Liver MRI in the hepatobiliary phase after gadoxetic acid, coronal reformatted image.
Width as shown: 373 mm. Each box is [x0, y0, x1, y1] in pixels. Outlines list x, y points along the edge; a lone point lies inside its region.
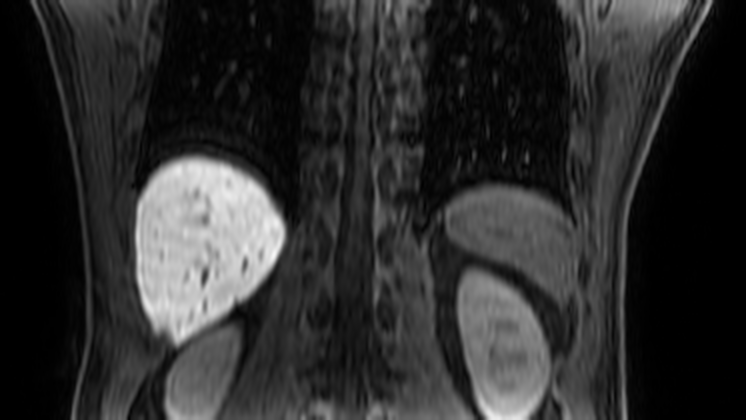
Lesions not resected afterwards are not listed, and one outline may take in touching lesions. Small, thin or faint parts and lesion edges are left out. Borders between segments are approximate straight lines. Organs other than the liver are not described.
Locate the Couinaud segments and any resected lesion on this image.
Segment VI is seen at outline 140,212 282,212 285,242 271,274 248,299 226,319 193,327 195,334 169,351 154,346 154,333 146,330 150,317 140,306 132,246. Segment VII is seen at outline 173,156 230,160 245,176 255,177 253,184 266,184 261,190 281,211 140,211 140,193 146,190 142,185 156,180 150,173.